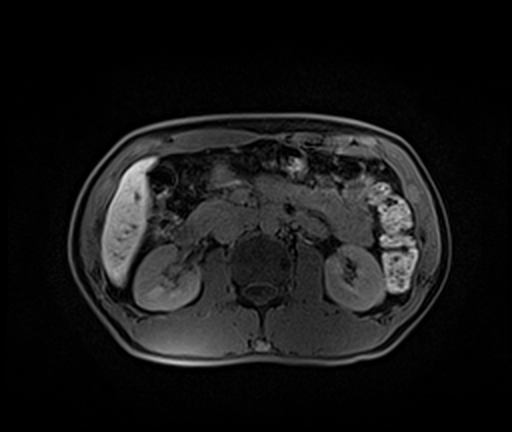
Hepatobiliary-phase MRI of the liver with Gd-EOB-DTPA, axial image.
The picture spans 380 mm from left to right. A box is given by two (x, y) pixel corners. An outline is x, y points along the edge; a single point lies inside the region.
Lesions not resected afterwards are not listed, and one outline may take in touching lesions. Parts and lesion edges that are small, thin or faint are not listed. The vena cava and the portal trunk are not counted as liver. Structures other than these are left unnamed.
Liver: outline (140, 160) (151, 160) (145, 170) (145, 225) (129, 260) (125, 277) (121, 283) (116, 283) (108, 275) (102, 257) (104, 226) (110, 204) (124, 174). The right back muscle group (paraspinal) is seen at outline (212, 308) (223, 308) (232, 312) (253, 312) (257, 316) (259, 325) (255, 330) (255, 337) (245, 344) (243, 353) (186, 355) (150, 347) (140, 339) (140, 332) (136, 326) (142, 318) (205, 316). Left back muscle group (paraspinal): outline (298, 304) (313, 306) (328, 316) (371, 318) (379, 322) (379, 333) (373, 341) (349, 351) (280, 351) (266, 339) (264, 326) (270, 314).
No lesion that was later resected is cut by this slice.